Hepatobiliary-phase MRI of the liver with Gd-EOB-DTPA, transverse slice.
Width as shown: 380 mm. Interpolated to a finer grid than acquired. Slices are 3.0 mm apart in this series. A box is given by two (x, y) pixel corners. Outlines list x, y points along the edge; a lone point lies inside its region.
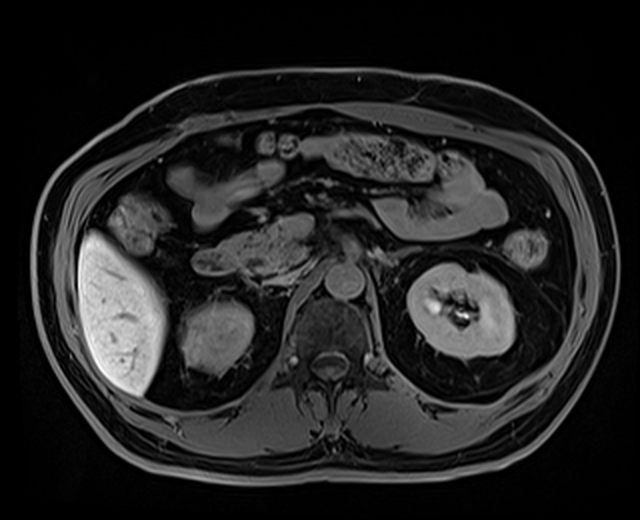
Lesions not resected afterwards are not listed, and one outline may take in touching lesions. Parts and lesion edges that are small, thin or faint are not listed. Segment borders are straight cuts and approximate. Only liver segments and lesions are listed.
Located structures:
- Segment V: outline (90, 236) (101, 238) (145, 278) (161, 306) (161, 323) (88, 343) (80, 313) (78, 260) (80, 248)
- Segment VI: outline (162, 322) (159, 355) (147, 387) (136, 395) (110, 381) (98, 367) (88, 344)
No lesion that was later resected is cut by this slice.